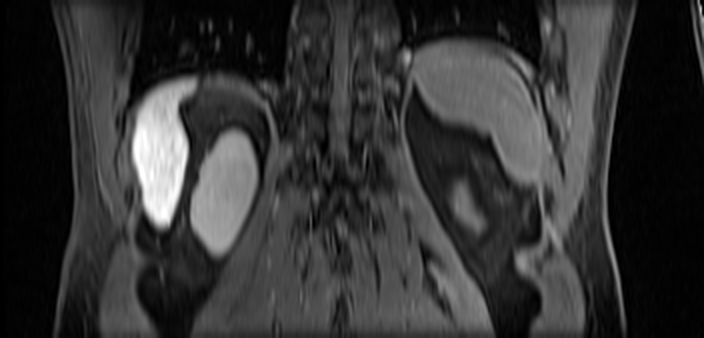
Preoperative liver MRI, hepatobiliary phase (gadoxetate), coronal reconstruction from the axial series.
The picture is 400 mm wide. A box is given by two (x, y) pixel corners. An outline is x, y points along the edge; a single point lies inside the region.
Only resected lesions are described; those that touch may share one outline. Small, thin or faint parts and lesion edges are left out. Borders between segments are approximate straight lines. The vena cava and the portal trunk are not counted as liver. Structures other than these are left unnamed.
Liver: outline (171, 79) (194, 79) (195, 88) (192, 94) (181, 96) (175, 112) (189, 143) (177, 209) (168, 226) (157, 226) (142, 204) (142, 191) (132, 162) (132, 138) (136, 125) (134, 117) (146, 104) (146, 96) (152, 95) (158, 85) (168, 85). Spleen: outline (432, 48) (475, 48) (511, 70) (513, 88) (525, 114) (531, 117) (535, 133) (531, 167) (524, 179) (506, 167) (500, 143) (490, 131) (475, 126) (472, 120) (442, 114) (438, 101) (428, 93) (430, 85) (420, 77) (424, 54).